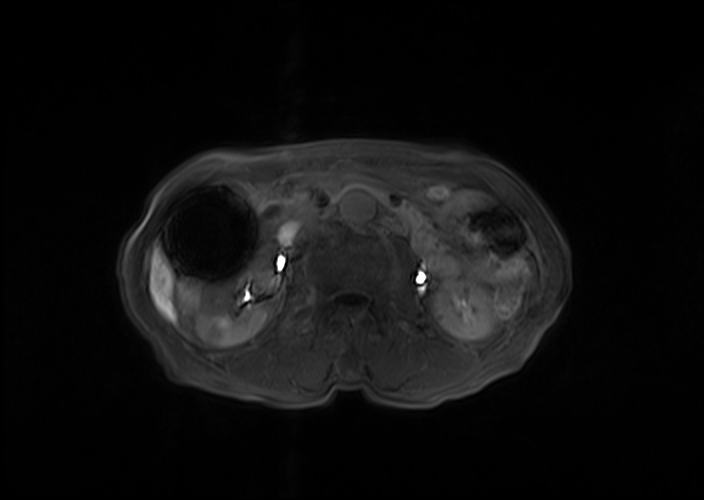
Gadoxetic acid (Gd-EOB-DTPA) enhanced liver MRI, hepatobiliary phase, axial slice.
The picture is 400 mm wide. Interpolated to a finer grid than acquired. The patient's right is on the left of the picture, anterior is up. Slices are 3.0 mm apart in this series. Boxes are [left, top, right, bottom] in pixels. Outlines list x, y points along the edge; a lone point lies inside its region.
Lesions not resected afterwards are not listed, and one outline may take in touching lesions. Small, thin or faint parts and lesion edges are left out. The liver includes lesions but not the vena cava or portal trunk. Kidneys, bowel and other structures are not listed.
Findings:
- Liver: outline 156,244 161,246 165,263 175,280 173,297 171,298 175,310 175,319 166,317 150,295 150,272 152,271 152,258 154,257
- Right paraspinal muscle group (erector spinae): (292, 362)
- Left paraspinal muscle group (erector spinae): outline 394,332 401,332 406,338 427,338 452,350 473,352 477,356 477,365 463,377 433,389 404,391 401,385 380,383 368,365 364,346 368,340 389,340